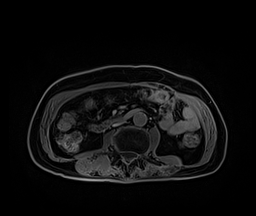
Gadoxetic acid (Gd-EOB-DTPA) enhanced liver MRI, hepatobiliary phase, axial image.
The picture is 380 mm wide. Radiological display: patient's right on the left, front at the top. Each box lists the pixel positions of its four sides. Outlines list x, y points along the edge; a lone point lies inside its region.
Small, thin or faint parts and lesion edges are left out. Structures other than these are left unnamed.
Right back muscle group (paraspinal): left=75, top=155, right=123, bottom=175. Left back muscle group (paraspinal): left=131, top=160, right=175, bottom=175.